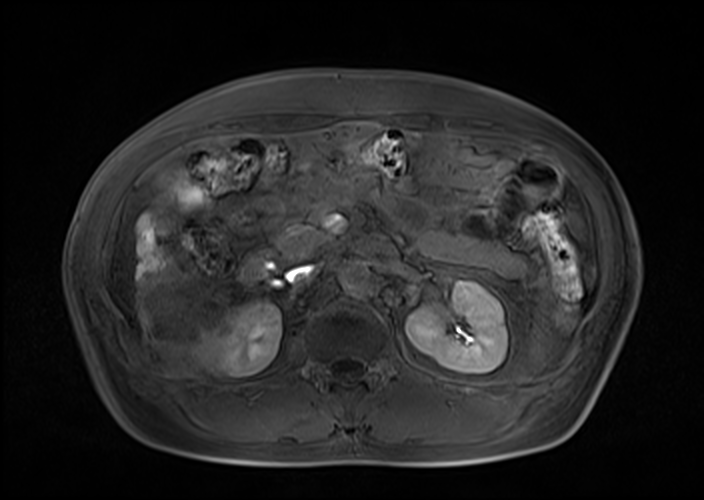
Gadoxetic acid (Gd-EOB-DTPA) enhanced liver MRI, hepatobiliary phase, transverse slice.
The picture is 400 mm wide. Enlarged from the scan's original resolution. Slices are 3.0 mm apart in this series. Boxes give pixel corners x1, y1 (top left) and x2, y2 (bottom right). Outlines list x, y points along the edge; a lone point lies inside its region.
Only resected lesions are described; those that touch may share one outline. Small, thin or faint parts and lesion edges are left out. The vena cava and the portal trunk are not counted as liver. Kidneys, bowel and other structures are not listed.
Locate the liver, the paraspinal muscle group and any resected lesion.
Liver: outline 144,214 151,218 153,235 165,256 165,263 217,296 231,314 231,333 223,339 196,343 193,349 187,350 181,365 170,365 158,357 148,338 142,335 138,319 136,270 142,264 136,251 136,224. The right paraspinal muscle group is seen at (301, 412). The left paraspinal muscle group lies at x1=360 y1=382 x2=515 y2=445. The focal liver lesion occupies x1=138 y1=276 x2=231 y2=355, longest diameter 58 mm here, hypointense to the surrounding liver.